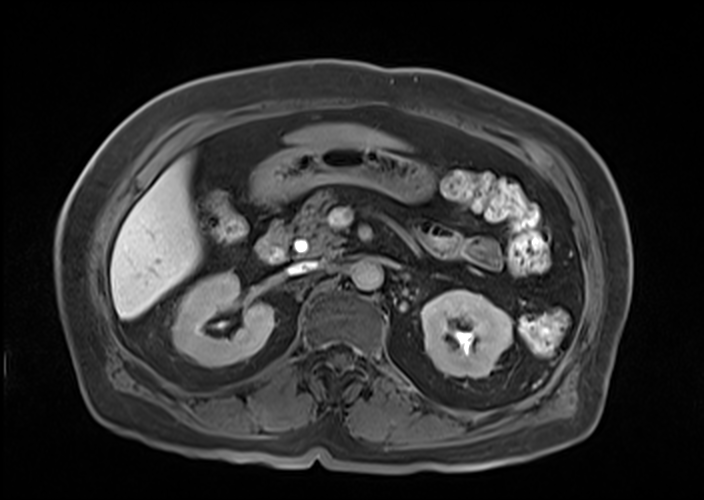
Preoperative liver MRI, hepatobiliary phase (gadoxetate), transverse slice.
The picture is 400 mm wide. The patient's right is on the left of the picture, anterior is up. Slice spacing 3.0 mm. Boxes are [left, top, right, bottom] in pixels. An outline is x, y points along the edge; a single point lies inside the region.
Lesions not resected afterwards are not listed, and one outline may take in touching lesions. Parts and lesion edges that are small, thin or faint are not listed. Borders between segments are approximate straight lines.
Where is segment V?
Outline 190,150 195,157 185,189 187,207 195,224 195,233 201,242 201,257 112,259 118,232 132,213 132,208 150,191 158,178.
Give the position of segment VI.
Outline 112,260 197,260 197,265 145,311 131,319 122,319 112,297.
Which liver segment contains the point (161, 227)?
Segment V.
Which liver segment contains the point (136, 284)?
Segment VI.
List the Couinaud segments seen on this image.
Segments III, V and VI.